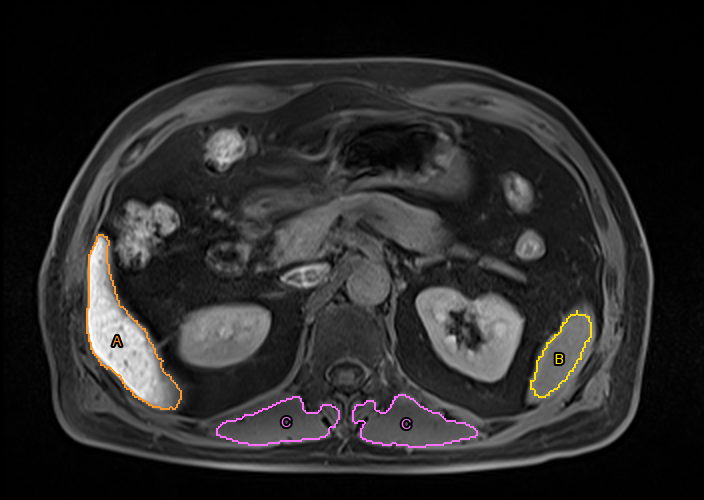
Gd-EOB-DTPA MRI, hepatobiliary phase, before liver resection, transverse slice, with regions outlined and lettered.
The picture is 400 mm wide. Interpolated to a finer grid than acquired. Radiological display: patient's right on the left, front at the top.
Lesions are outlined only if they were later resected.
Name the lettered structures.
A: liver
B: spleen
C: paraspinal musculature